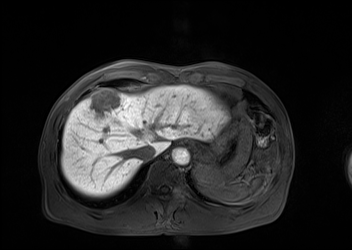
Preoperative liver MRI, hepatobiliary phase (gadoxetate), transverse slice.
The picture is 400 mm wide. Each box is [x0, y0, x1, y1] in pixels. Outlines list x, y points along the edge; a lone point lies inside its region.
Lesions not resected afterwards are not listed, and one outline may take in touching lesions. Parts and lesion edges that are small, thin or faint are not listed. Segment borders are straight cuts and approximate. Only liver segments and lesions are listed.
{"segment I": "outline 155,140 166,140 169,141 170,143 163,151 157,155 155,155 154,148 149,144 149,142", "segment II": "outline 181,85 205,91 212,96 225,111 227,115 226,121 210,138 204,140 193,137 179,137 167,140 155,135 155,117 151,90 158,87", "segment IV": "outline 104,89 126,95 141,95 150,91 154,117 153,140 147,142 95,94", "segment VII": "outline 119,153 132,153 134,158 140,161 140,164 121,187 105,195 89,195 78,190 67,179 62,168 63,154 96,155", "segment VIII": "outline 94,94 137,133 146,142 146,144 133,148 132,152 96,154 63,153 64,129 72,110 80,102 88,99", "focal liver lesion": "outline 104,90 108,90 119,95 120,103 118,107 110,110 109,112 107,111 104,117 96,118 95,111 89,107 91,97 95,93; in segments IV and VIII; longest diameter 38 mm here; hypointense relative to the liver"}